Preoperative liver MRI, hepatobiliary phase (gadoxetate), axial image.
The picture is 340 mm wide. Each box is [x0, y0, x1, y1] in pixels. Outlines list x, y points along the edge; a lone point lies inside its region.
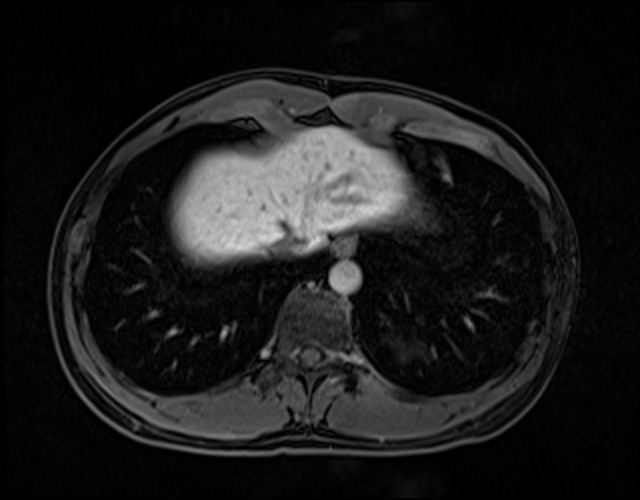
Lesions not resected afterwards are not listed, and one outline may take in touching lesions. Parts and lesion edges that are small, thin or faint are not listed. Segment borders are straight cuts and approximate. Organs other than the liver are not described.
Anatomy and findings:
- Segment I: [300, 228, 325, 249]
- Segment II: [310, 126, 407, 233]
- Segment IV: outline 306,130 309,130 309,227 296,233 280,225 214,154 265,154
- Segment VII: [188, 250, 257, 261]
- Segment VIII: outline 206,154 213,154 231,177 285,228 281,237 261,249 186,249 182,245 174,229 174,200 194,164
No resected lesion lies on this slice.